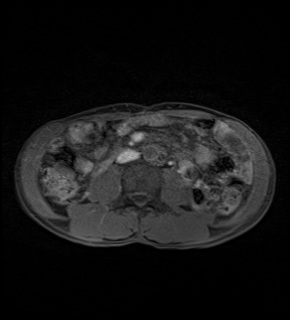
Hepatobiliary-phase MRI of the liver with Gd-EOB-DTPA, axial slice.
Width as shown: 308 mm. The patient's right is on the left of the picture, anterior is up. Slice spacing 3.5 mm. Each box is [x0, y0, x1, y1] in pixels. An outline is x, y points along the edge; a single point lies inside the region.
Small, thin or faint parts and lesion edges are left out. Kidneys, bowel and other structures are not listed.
Right back muscle group (paraspinal): outline 123,211 134,216 136,220 137,229 129,235 117,238 79,236 71,230 71,222 78,216 92,212 120,213. Left back muscle group (paraspinal): outline 167,212 174,217 190,217 202,222 208,232 207,238 196,242 161,242 143,232 142,223 149,215 159,214 161,216.